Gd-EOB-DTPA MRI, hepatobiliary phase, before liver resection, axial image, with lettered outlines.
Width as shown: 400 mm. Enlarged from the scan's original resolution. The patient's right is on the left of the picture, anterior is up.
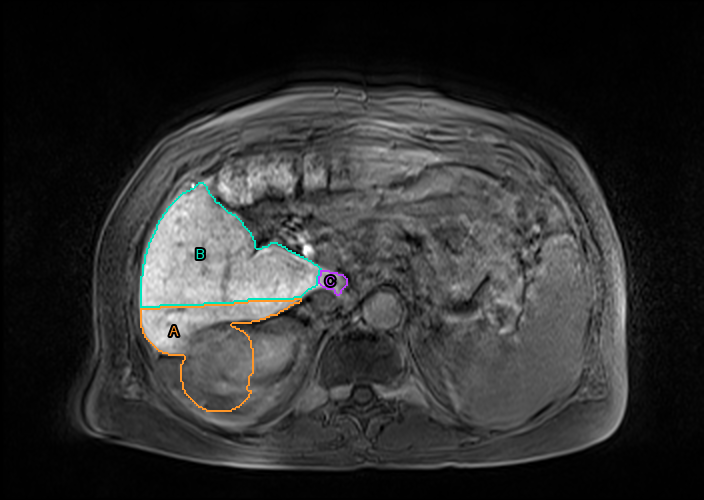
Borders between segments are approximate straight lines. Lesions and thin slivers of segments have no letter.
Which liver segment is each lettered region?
A: S6
B: S5
C: S1